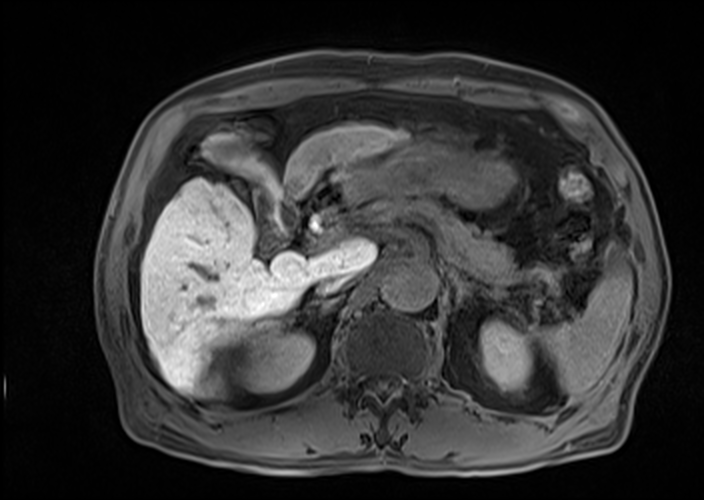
Gadoxetic acid (Gd-EOB-DTPA) enhanced liver MRI, hepatobiliary phase, axial slice.
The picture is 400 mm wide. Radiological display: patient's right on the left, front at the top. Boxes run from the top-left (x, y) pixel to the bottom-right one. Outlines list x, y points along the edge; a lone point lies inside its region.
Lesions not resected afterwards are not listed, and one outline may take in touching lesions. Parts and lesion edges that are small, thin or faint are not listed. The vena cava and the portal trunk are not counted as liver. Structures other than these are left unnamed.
The liver is seen at outline 192,180 223,186 245,206 253,222 253,257 266,268 284,252 309,262 350,238 367,238 377,246 377,257 369,265 353,273 312,277 287,309 256,317 214,343 207,352 199,391 174,387 164,377 142,325 146,248 164,208 and outline 346,126 375,126 397,132 401,137 377,153 349,161 334,161 322,167 315,183 296,201 284,183 292,154 310,138. The spleen is seen at outline 610,264 621,268 625,282 625,305 617,320 613,347 589,385 566,389 560,385 556,362 548,353 548,334 565,330 580,319. The right paraspinal muscle group (erector spinae) occupies (220, 404) to (377, 453). The left paraspinal muscle group (erector spinae) is seen at (386, 404) to (541, 461).